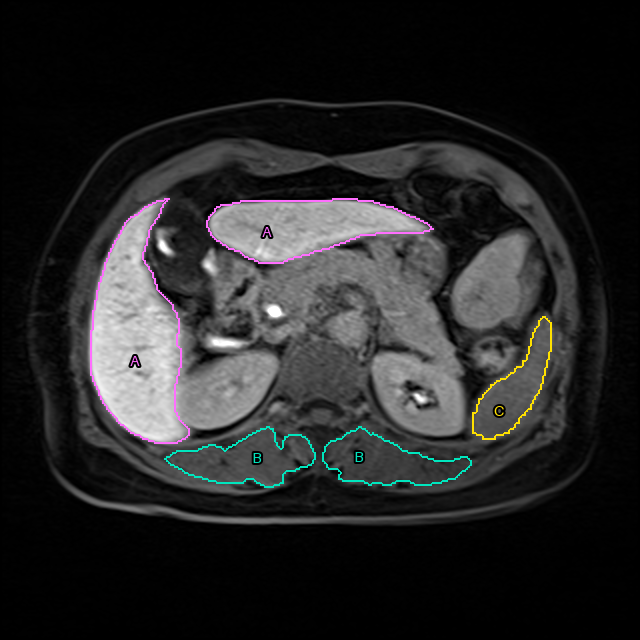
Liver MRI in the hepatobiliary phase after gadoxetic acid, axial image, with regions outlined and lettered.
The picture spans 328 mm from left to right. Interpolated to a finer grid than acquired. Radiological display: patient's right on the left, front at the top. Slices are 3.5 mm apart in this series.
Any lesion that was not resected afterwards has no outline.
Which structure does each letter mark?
A: liver
B: back muscle group (paraspinal)
C: spleen